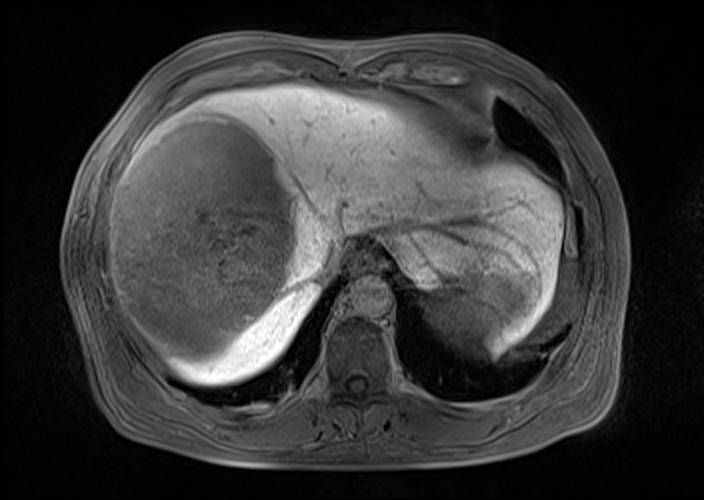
Gd-EOB-DTPA MRI, hepatobiliary phase, before liver resection, axial image.
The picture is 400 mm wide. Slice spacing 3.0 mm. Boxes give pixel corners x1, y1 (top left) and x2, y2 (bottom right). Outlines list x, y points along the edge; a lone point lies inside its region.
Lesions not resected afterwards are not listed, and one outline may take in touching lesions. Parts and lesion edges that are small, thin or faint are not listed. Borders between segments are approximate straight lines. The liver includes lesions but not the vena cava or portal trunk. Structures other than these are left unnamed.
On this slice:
- Liver: outline 274,86 389,108 472,168 509,164 545,182 561,202 563,239 543,319 492,361 488,340 520,315 518,294 475,279 422,287 402,271 388,232 370,227 342,233 337,247 327,238 311,280 317,297 267,365 205,385 176,373 114,287 118,180 136,146 184,106
- Spleen: outline 504,292 505,299 499,302 501,315 493,318 491,329 454,331 440,321 440,314 443,314 444,310 462,306 485,306 486,302 496,299 496,294
- Lesion: outline 194,112 239,116 261,132 273,146 293,194 295,227 299,228 291,271 281,291 253,318 231,353 205,361 170,353 158,343 130,309 114,259 116,222 144,146 170,122; in segment VIII; longest diameter 142 mm here; hypointense to the surrounding liver